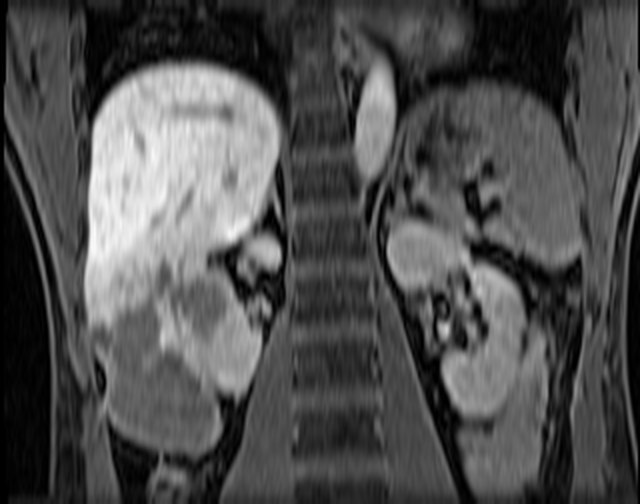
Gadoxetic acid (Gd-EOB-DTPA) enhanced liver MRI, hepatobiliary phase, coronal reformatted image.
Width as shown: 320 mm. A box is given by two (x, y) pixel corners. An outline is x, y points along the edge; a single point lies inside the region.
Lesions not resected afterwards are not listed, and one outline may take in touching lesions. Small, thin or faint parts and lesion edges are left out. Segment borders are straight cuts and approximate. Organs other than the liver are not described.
Anatomy and findings:
- Segment VI (right posterior section, inferior): (152, 306)
- Segment VII (right posterior section, superior): (181, 125)
- Liver lesion: (86, 259)-(227, 454); in segment VI; measuring 102 mm on this slice; hypointense to the surrounding liver